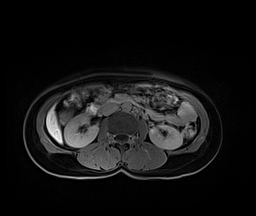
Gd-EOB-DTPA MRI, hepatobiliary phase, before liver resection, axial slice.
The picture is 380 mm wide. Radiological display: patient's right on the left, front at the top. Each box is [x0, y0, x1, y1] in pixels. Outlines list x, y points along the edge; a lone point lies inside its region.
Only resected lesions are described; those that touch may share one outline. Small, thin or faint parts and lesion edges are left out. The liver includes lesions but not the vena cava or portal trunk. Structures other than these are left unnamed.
The liver occupies outline 52,108 53,108 55,121 61,135 61,142 59,142 49,132 47,127 47,123 46,122 47,115. The right paraspinal muscle group (erector spinae) is seen at [78, 145, 119, 169]. The left paraspinal muscle group (erector spinae) is seen at [125, 147, 167, 169].
No resected lesion lies on this slice.